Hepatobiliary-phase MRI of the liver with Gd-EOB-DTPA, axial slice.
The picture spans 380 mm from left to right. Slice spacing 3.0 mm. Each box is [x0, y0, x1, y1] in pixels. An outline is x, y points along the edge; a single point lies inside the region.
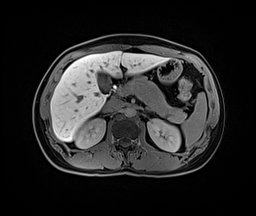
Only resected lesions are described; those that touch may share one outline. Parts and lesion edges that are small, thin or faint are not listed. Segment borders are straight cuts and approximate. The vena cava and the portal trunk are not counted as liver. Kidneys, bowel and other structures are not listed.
Located structures:
- Liver: outline 113,51 120,51 122,54 151,54 167,59 136,73 129,73 121,62 118,75 112,75 100,68 96,73 96,82 99,91 105,96 103,104 95,113 82,122 75,130 71,140 60,139 53,129 51,100 62,75 72,63 83,57
- Spleen: outline 201,92 203,92 205,95 205,118 202,127 203,128 199,136 189,146 187,146 186,136 183,130 182,124 193,114 197,102 197,97
- Right paraspinal muscle group (erector spinae): outline 104,147 108,147 110,151 112,148 115,148 117,152 120,151 122,153 122,160 117,167 93,167 79,164 73,160 73,156 77,153 89,153 92,155 96,151
- Left paraspinal muscle group (erector spinae): outline 142,152 154,155 159,158 162,156 175,157 178,159 178,163 163,168 137,168 132,165 130,155 132,153 138,153 139,155 135,158 138,160
This slice passes through no resected lesion.